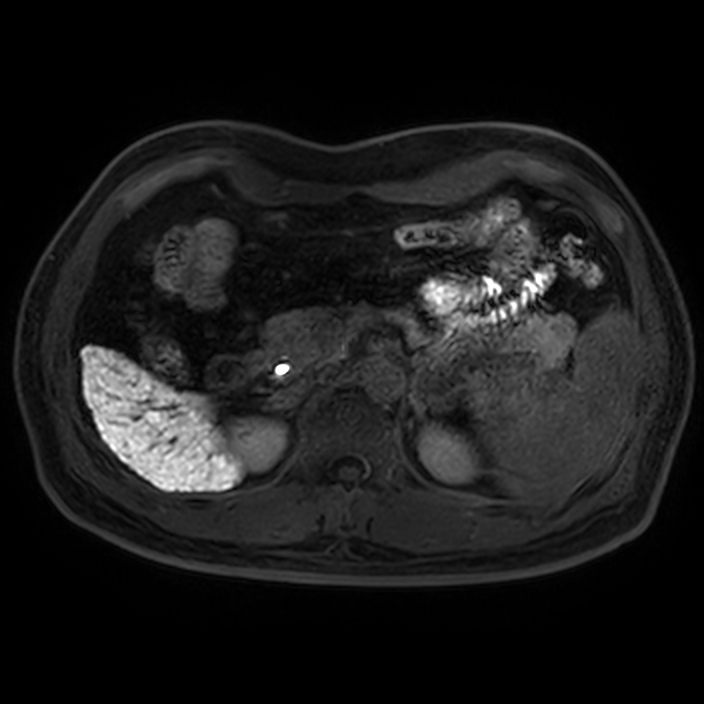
Liver MRI in the hepatobiliary phase after gadoxetic acid, axial slice.
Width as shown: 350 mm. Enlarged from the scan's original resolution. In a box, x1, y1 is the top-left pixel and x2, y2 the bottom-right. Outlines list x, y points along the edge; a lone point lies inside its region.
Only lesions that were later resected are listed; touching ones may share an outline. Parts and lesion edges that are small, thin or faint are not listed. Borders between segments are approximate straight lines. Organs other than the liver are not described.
S5 lies at outline 86,348 111,352 148,378 187,394 211,433 129,463 122,459 104,437 84,395 82,352. S6 occupies outline 208,434 222,450 243,464 245,479 239,485 229,489 162,489 148,483 130,465.
This slice passes through no resected lesion.